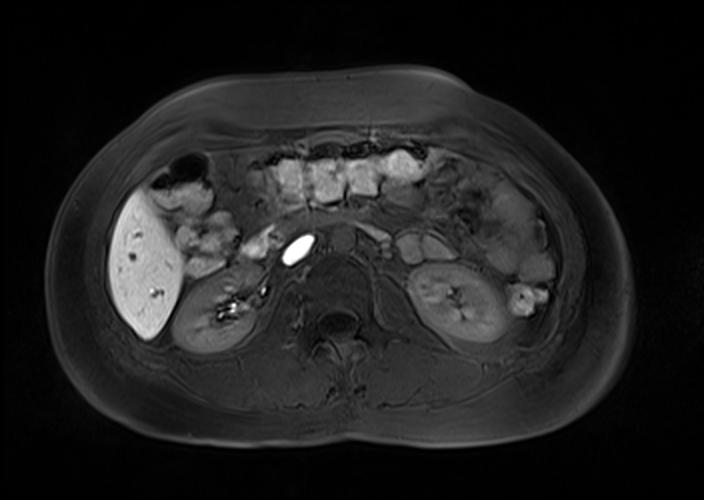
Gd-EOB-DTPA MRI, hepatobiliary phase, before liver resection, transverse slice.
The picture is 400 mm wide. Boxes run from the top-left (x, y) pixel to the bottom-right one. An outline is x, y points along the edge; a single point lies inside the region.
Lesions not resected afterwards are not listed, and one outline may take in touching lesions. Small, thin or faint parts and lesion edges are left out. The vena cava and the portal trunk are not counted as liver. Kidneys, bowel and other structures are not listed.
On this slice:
- Liver: outline 136,188 141,190 143,201 179,258 179,285 173,307 161,329 151,337 142,337 122,315 118,304 114,303 108,273 110,242 116,222
- Right paraspinal muscle group (erector spinae): (284, 378)
- Left paraspinal muscle group (erector spinae): (407, 374)
No lesion that was later resected is cut by this slice.